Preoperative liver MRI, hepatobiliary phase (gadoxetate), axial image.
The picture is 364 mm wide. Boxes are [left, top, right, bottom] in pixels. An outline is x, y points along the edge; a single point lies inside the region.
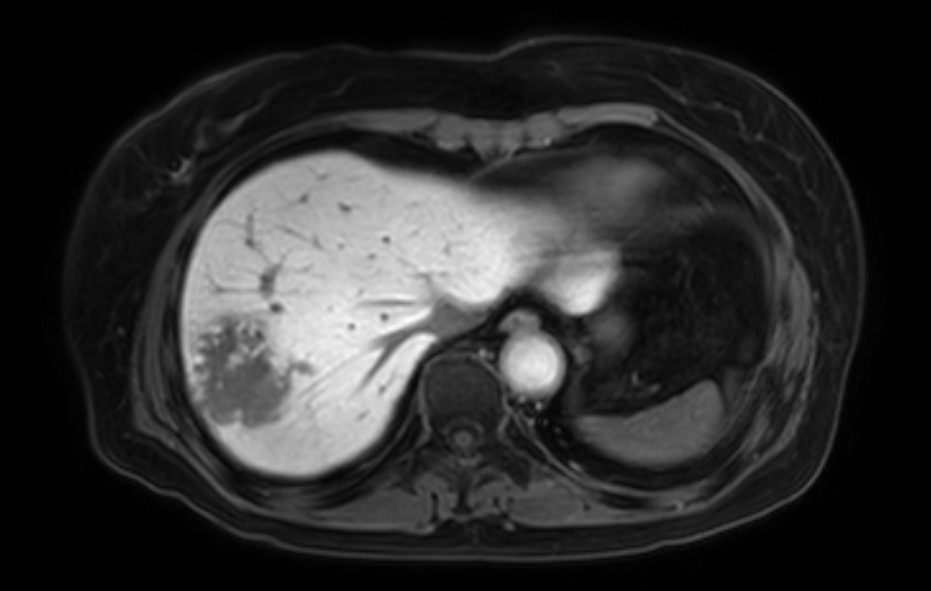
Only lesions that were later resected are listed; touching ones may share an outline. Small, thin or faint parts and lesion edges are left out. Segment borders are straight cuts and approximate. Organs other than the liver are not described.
Segment II (left lateral section, superior) occupies outline 361,157 465,185 553,197 571,212 587,238 621,251 622,266 597,307 583,315 564,310 536,286 513,287 479,307 449,296 433,313 427,311 414,303. Segment IV (left medial section) occupies outline 324,151 360,157 415,306 200,230 214,204 261,169. Segment VII (right posterior section, superior) occupies outline 424,332 440,342 424,353 410,376 385,433 363,452 315,474 273,474 244,465 200,421 187,389. Segment VIII (right anterior section, superior): outline 199,231 429,312 426,331 187,387 181,303 185,267. The lesion occupies outline 227,315 256,318 272,334 277,371 287,383 287,406 278,423 217,424 204,407 195,381 195,338 212,318, located in segments VII and VIII, longest diameter 49 mm here, hypointense relative to the liver.